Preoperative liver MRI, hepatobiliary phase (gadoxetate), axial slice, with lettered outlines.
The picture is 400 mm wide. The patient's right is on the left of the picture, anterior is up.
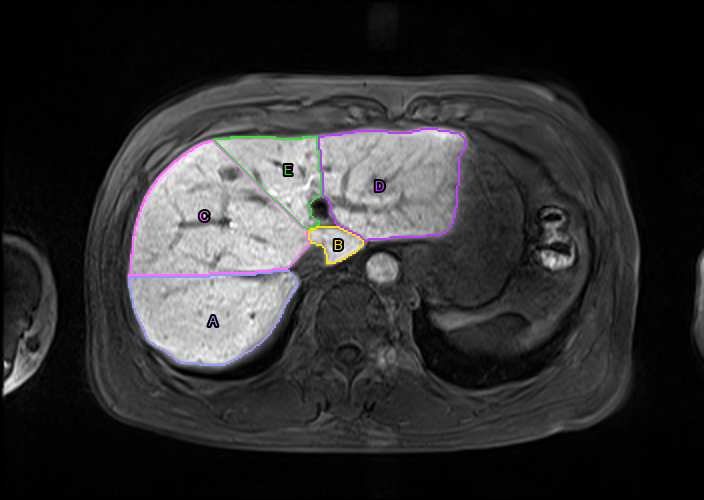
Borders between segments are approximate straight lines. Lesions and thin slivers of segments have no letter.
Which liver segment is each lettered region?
A: segment VII
B: segment I
C: segment VIII
D: segment II
E: segment IV